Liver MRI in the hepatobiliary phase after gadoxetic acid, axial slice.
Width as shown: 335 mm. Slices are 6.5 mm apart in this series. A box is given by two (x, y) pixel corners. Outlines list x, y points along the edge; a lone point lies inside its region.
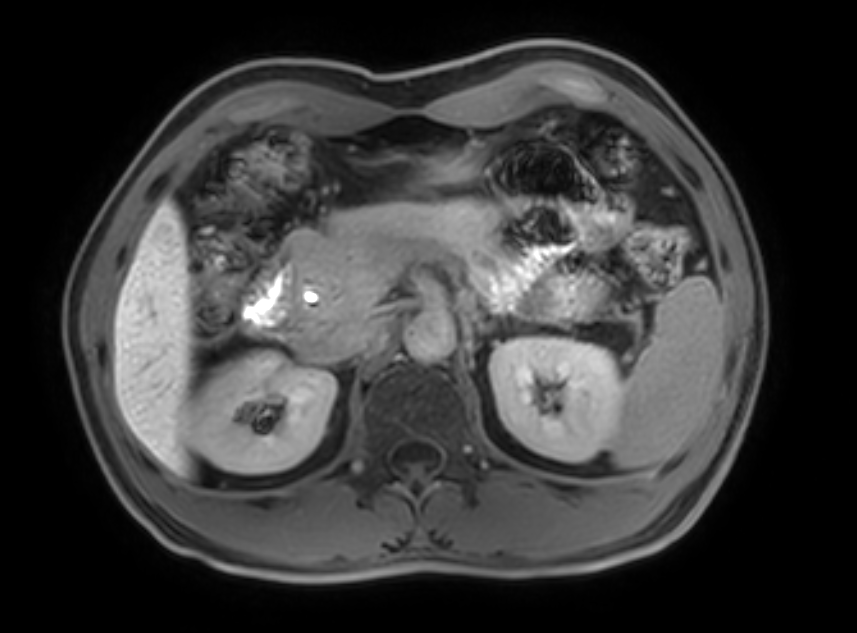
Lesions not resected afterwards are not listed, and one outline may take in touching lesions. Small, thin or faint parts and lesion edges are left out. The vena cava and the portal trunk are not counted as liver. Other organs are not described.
Liver: outline (159, 208) (176, 214) (184, 258) (186, 360) (175, 415) (177, 469) (161, 465) (136, 439) (122, 414) (112, 376) (116, 312) (125, 271). The spleen occupies outline (682, 281) (705, 281) (717, 300) (717, 374) (697, 423) (654, 462) (628, 466) (617, 453) (624, 401) (635, 367) (655, 342) (659, 304). The right paraspinal muscle group (erector spinae) is seen at (330, 522). Left paraspinal muscle group (erector spinae): (507, 519).
No resected lesion lies on this slice.